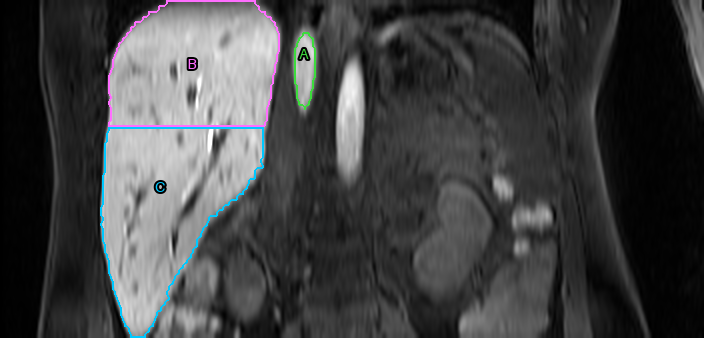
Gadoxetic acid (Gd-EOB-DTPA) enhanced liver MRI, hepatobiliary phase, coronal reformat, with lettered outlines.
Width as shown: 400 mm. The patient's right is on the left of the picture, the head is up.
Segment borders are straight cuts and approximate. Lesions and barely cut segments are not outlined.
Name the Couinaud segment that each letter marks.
A: segment I (caudate lobe)
B: segment VIII (right anterior section, superior)
C: segment V (right anterior section, inferior)